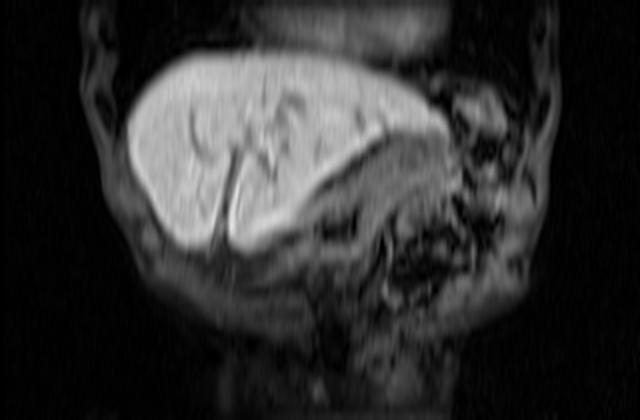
Liver MRI in the hepatobiliary phase after gadoxetic acid, coronal reformat.
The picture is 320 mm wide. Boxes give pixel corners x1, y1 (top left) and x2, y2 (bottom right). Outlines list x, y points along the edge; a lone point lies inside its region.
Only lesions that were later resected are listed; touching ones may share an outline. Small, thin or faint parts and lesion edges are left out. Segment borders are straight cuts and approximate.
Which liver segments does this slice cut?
Couinaud segments II, III, IV and V.
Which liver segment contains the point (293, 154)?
Couinaud segment III.